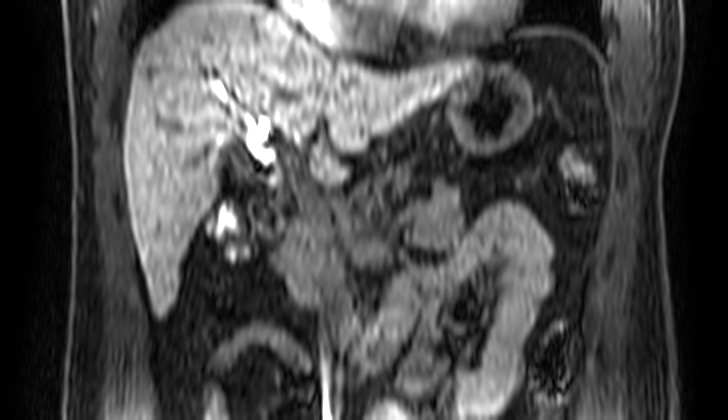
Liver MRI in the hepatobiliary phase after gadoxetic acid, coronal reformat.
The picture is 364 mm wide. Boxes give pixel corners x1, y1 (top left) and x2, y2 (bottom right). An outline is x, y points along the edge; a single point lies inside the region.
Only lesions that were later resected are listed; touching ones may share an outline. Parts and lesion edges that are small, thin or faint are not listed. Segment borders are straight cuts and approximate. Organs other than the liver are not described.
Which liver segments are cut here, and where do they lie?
Couinaud segment I: outline 311,120 321,121 331,146 343,156 347,174 340,183 323,183 310,170 312,145 316,137 303,135 302,128. Couinaud segment II: outline 318,52 329,64 356,64 383,76 437,60 472,60 473,66 466,75 407,111 390,127 325,127 320,119 302,122 314,94 314,77 320,70. Couinaud segment III lies at outline 326,128 383,128 383,130 369,135 367,142 358,151 341,155 332,146. Couinaud segment IV lies at outline 284,24 295,36 312,44 319,56 319,70 313,77 313,94 307,101 302,127 295,127 286,114 290,93 286,90 288,77 284,70 288,66. Couinaud segment V is seen at outline 126,124 225,124 229,133 217,157 217,190 189,237 179,261 175,294 162,315 152,306 130,218 124,170. Couinaud segment VIII occupies outline 188,0 255,0 281,17 289,119 232,83 215,79 226,123 126,123 132,77 144,41.
No resected lesion lies on this slice.